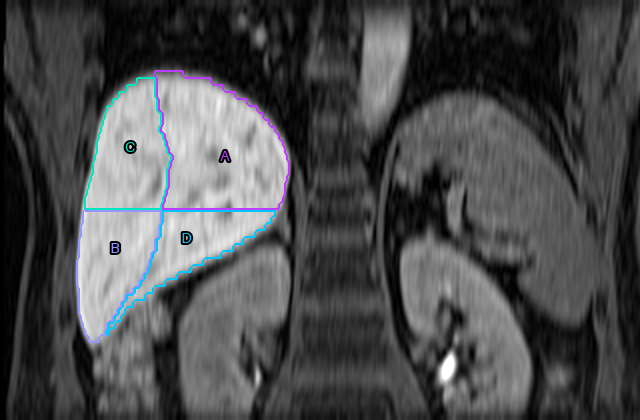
Gd-EOB-DTPA MRI, hepatobiliary phase, before liver resection, coronal reconstruction from the axial series, with lettered outlines.
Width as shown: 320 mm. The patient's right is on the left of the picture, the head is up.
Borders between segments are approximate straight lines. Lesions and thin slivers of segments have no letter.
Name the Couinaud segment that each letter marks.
A: S7
B: S5
C: S8
D: S6